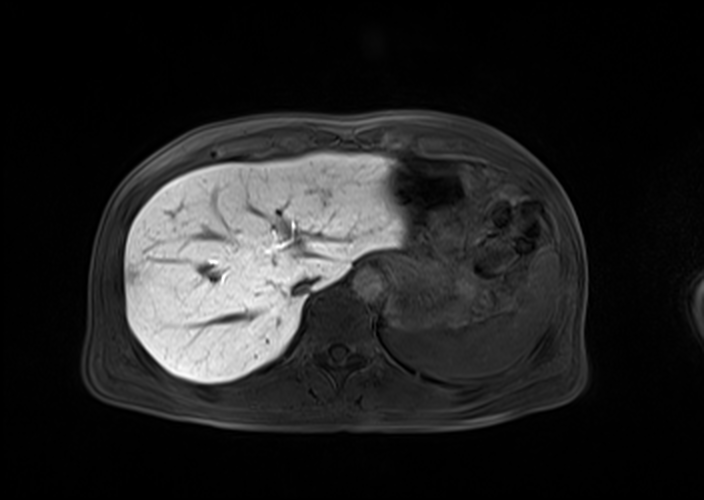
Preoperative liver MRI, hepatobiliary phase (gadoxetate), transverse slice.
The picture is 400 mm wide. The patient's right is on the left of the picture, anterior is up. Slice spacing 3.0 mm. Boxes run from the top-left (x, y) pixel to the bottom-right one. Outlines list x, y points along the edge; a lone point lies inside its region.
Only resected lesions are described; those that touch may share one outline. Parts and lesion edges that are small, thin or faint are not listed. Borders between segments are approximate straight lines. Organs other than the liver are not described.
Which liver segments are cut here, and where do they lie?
Segment I lies at (331, 270). Segment II is seen at (343, 202). Segment IV lies at (252, 204). Segment VII lies at (229, 346). Segment VIII lies at (175, 270).
No lesion that was later resected is cut by this slice.